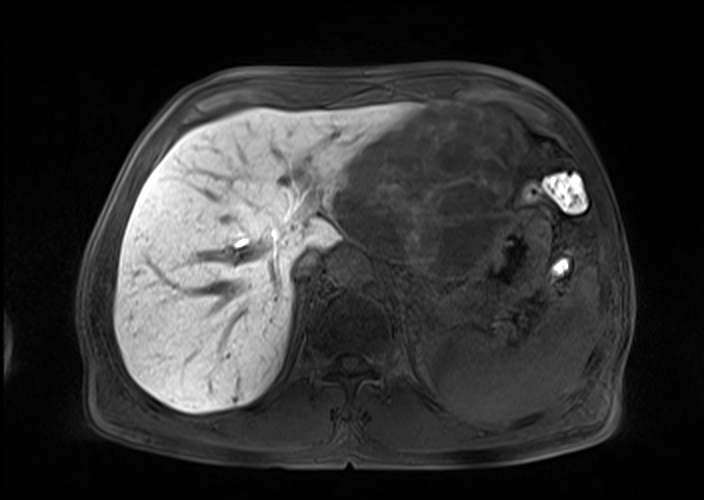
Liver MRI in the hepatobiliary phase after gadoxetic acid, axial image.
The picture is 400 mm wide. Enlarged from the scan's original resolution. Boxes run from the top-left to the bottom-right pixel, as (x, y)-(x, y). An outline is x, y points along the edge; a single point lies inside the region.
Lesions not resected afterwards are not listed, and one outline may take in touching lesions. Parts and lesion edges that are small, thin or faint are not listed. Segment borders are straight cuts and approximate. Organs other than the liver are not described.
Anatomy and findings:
- Segment I: (314, 234)
- Segment II: (423, 182)
- Segment IV: (252, 159)
- Segment VII: (216, 350)
- Segment VIII: (179, 240)
- Hepatic lesion: (326, 102)-(507, 279); in segment II; longest diameter 111 mm here; hypointense relative to the liver